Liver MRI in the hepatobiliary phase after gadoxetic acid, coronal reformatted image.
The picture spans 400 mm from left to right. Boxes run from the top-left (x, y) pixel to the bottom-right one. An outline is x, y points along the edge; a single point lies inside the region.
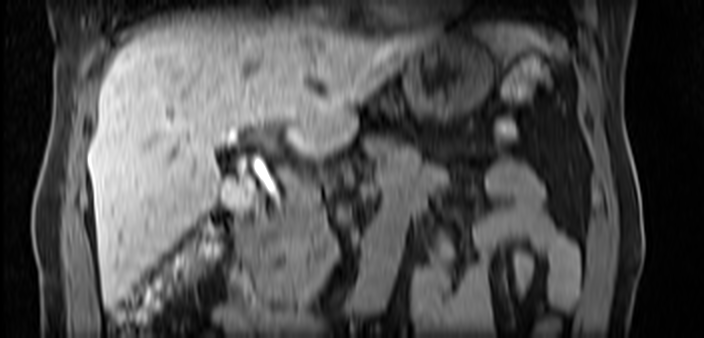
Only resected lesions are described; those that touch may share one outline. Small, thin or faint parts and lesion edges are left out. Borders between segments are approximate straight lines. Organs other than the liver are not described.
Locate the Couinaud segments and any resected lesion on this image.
Segment 1: (314, 126). Segment 2: (331, 58). Segment 3 is seen at (339, 95). Segment 4: (281, 40). Segment 5 lies at (150, 183). Segment 8 lies at (196, 67).